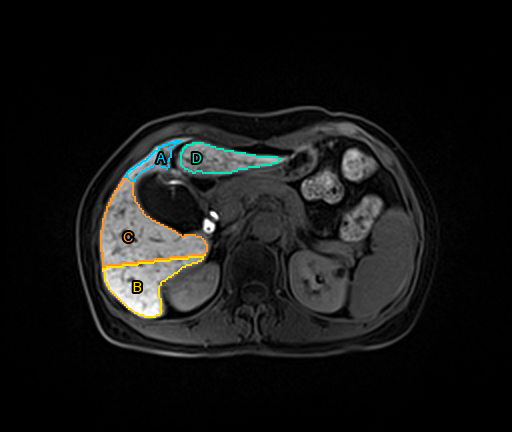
Gd-EOB-DTPA MRI, hepatobiliary phase, before liver resection, axial slice, with lettered outlines.
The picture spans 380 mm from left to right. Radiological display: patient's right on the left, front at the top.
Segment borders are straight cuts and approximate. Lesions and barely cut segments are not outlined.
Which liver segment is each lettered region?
A: segment IV (left medial section)
B: segment VI (right posterior section, inferior)
C: segment V (right anterior section, inferior)
D: segment III (left lateral section, inferior)